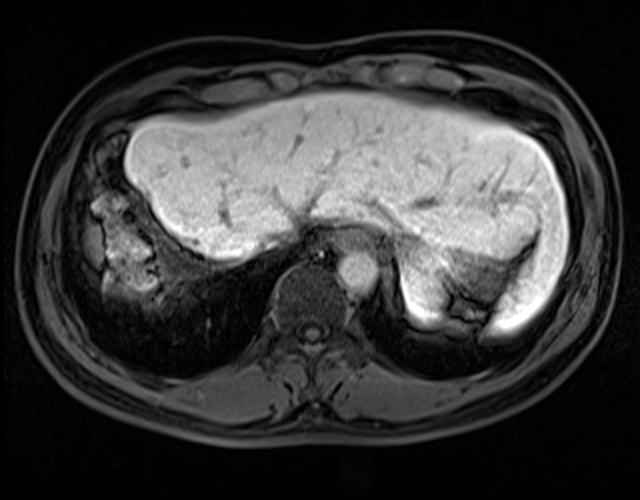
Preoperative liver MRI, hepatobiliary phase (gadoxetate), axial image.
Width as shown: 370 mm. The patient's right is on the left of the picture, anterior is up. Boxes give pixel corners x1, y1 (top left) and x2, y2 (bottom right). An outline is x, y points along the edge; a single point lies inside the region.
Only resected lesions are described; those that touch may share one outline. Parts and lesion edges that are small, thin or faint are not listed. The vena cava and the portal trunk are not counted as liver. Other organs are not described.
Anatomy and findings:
- Liver: outline 334,92 451,110 539,142 567,224 563,267 539,313 492,333 502,300 540,245 541,227 503,259 477,251 452,255 437,274 437,309 420,319 402,293 420,247 413,233 304,213 249,253 216,257 168,229 126,171 128,146 146,120 215,120